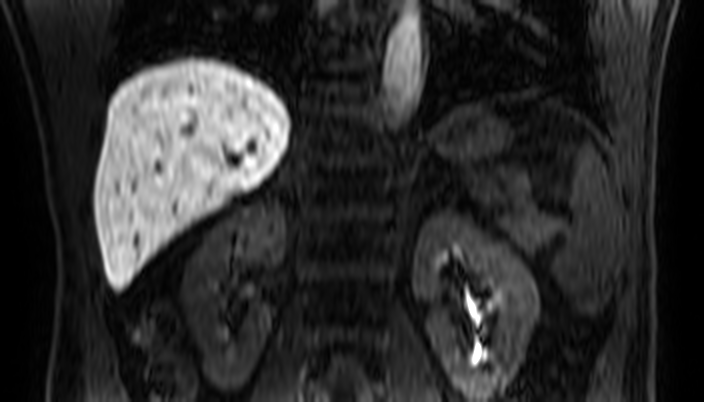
Gd-EOB-DTPA MRI, hepatobiliary phase, before liver resection, coronal reconstruction from the axial series.
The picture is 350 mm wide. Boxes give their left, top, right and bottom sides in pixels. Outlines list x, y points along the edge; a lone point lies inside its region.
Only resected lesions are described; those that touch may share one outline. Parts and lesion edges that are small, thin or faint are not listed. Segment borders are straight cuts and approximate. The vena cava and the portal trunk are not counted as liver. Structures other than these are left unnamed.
Anatomy and findings:
- Liver: left=94, top=60, right=289, bottom=288
- Spleen: left=554, top=153, right=621, bottom=300
No resected lesion lies on this slice.